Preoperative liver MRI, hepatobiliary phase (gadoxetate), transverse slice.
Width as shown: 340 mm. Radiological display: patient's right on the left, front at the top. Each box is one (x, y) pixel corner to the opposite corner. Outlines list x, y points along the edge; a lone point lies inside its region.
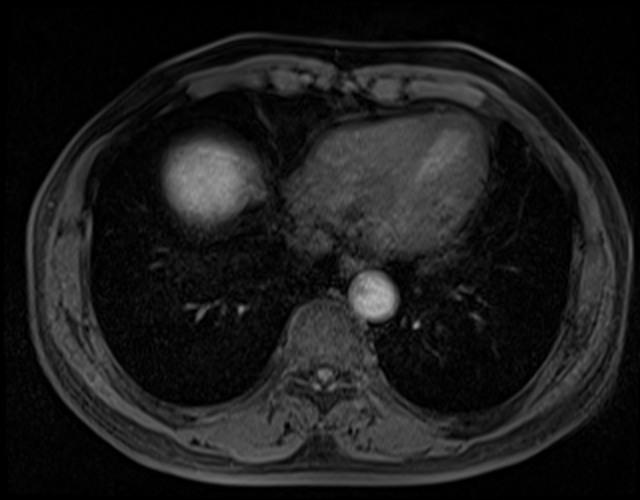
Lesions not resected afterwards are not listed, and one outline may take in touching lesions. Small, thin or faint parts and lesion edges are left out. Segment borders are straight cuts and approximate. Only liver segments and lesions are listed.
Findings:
- S4: outline 196,144 215,144 233,152 239,158 243,164 243,179 237,197 231,191 224,189 183,151 180,151
- S8: outline 178,152 183,152 237,198 231,213 217,219 202,219 186,213 174,201 166,185 166,168